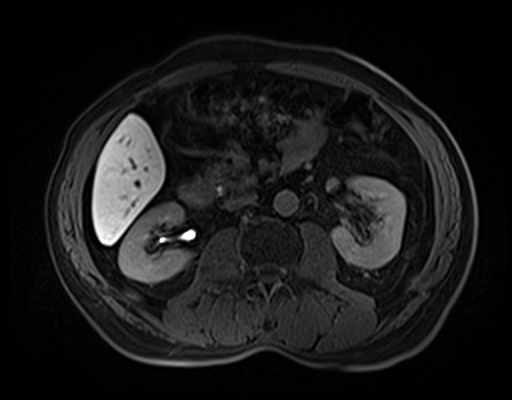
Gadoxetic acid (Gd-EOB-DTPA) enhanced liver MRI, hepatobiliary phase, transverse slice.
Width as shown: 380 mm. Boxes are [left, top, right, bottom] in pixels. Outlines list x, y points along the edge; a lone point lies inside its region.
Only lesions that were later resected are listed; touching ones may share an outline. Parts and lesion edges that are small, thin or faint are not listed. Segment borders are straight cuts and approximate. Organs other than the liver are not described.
Anatomy and findings:
- Segment V: [94, 114, 163, 189]
- Segment VI: [92, 188, 157, 243]
No resected lesion lies on this slice.